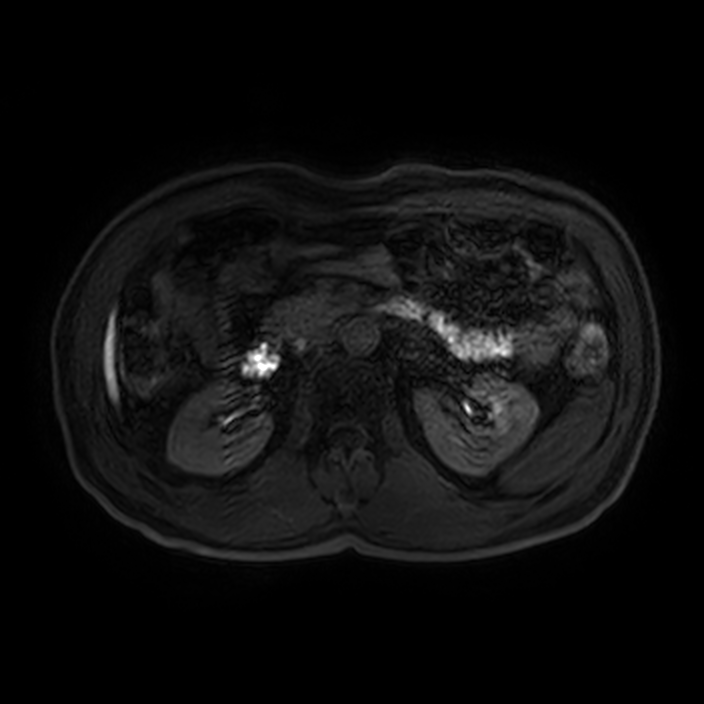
Hepatobiliary-phase MRI of the liver with Gd-EOB-DTPA, transverse slice.
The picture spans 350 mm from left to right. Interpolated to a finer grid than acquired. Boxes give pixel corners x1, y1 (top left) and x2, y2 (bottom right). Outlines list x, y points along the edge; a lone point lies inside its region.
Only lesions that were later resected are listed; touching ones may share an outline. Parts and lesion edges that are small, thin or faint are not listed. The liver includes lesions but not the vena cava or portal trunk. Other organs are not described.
{"spleen": "outline 580,400 591,400 599,412 599,429 591,436 589,449 551,481 531,491 506,491 502,476 523,462 538,436 559,424 560,418", "right paraspinal musculature": "outline 304,460 309,462 310,474 327,472 339,482 337,495 325,496 333,506 327,523 285,537 262,539 224,533 198,519 196,510 200,506 251,498", "left paraspinal musculature": "outline 394,462 403,462 423,474 448,500 503,512 503,523 496,523 487,537 457,541 398,541 382,535 366,523 364,506 372,500 358,491 358,476 368,470 385,474"}
This slice passes through no resected lesion.